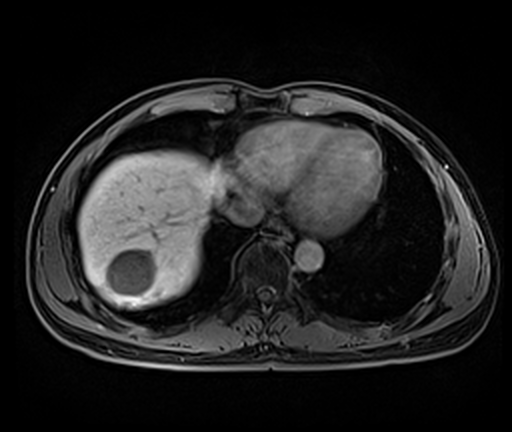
Gadoxetic acid (Gd-EOB-DTPA) enhanced liver MRI, hepatobiliary phase, axial image.
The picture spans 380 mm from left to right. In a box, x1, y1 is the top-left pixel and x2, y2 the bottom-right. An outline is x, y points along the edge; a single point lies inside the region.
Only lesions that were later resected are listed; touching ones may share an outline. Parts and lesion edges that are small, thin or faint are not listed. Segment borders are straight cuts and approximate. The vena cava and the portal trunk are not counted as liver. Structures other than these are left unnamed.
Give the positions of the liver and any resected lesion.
The liver is seen at outline 160,152 187,154 204,166 217,170 223,176 223,191 219,197 209,202 205,223 201,226 199,234 199,263 187,287 175,295 153,303 135,307 118,305 106,299 88,279 78,231 80,212 94,182 114,162 126,156. Lesion: outline 134,248 153,254 157,266 155,285 143,295 120,295 106,287 104,270 116,254, located in segment VII, longest diameter 42 mm here, hypointense to the surrounding liver.